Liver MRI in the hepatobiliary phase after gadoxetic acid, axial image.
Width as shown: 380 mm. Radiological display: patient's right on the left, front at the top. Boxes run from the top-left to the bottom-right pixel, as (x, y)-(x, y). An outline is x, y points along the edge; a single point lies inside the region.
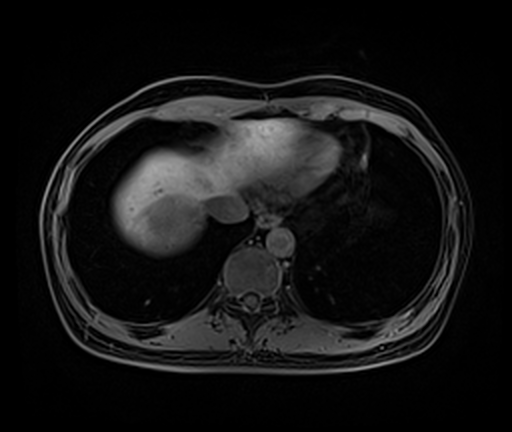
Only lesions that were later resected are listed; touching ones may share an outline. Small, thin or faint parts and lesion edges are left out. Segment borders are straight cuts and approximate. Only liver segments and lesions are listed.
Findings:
- Segment II (left lateral section, superior): (234, 120)-(295, 179)
- Segment IV (left medial section): outline (232, 128) (235, 128) (241, 179) (233, 189) (220, 193) (214, 191) (202, 160) (207, 160) (214, 148) (223, 144) (232, 135)
- Segment VII (right posterior section, superior): outline (120, 194) (162, 206) (205, 214) (203, 231) (193, 241) (173, 251) (140, 249) (126, 235) (118, 221) (116, 202)
- Segment VIII (right anterior section, superior): outline (160, 152) (199, 158) (203, 162) (215, 192) (199, 202) (203, 213) (120, 193) (142, 162)
- Focal liver lesion: (132, 194)-(205, 251); in segment VII, partly also segment VIII; 58 mm across on this slice; darker than the surrounding parenchyma